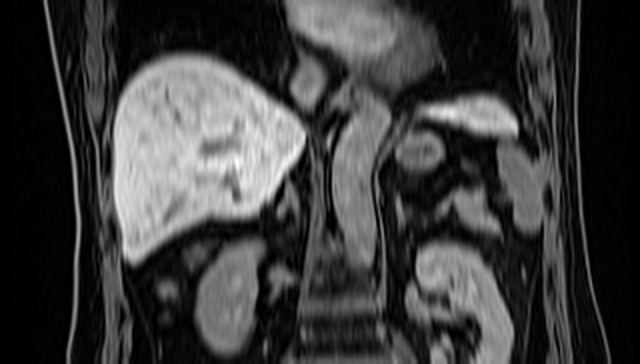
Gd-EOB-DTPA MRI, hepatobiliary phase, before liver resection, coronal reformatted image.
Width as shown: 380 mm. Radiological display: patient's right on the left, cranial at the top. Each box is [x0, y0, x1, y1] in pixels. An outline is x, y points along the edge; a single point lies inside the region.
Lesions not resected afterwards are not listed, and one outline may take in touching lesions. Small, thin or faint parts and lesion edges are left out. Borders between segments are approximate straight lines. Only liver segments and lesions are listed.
Couinaud segment II lies at outline 463,96 496,96 513,117 517,135 512,141 505,141 498,130 474,130 472,125 464,125 462,120 431,120 428,115 420,114 422,107 430,106 433,101 460,101. Couinaud segment V occupies outline 114,172 201,172 197,183 201,188 197,203 199,221 183,226 180,232 172,232 140,262 131,262 124,256 122,246. Couinaud segment VI: outline 202,172 281,172 281,175 271,195 256,211 249,211 247,216 203,216 200,221 198,203 202,188 198,183. Couinaud segment VII is seen at outline 184,51 201,51 203,56 224,61 295,117 303,140 284,171 202,171 208,132 200,125 200,112 190,104 192,97 180,74. Couinaud segment VIII: outline 168,51 183,51 179,74 191,97 189,104 199,112 199,125 207,132 201,171 114,171 114,122 126,87 143,66.
No lesion that was later resected is cut by this slice.